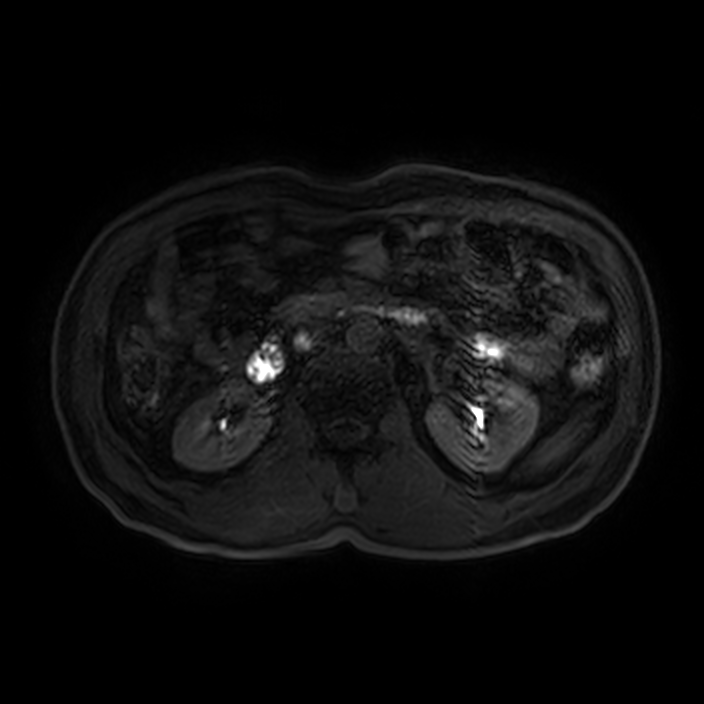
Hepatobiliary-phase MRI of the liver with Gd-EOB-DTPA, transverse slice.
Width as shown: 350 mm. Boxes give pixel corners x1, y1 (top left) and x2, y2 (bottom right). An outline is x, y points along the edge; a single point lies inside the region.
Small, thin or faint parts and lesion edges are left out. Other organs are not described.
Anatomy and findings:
- Spleen: outline 568,424 575,424 577,426 577,435 573,443 569,446 569,449 564,451 555,460 555,463 547,467 542,467 535,475 528,475 524,471 524,464 548,440 551,440
- Right paraspinal muscle group (erector spinae): outline 302,456 312,466 337,462 341,468 337,491 325,492 333,504 325,519 291,533 256,537 212,527 190,513 190,502 243,492 270,470
- Left paraspinal muscle group (erector spinae): outline 384,458 411,460 441,478 450,490 482,502 501,504 507,513 499,523 483,531 453,539 406,539 376,531 362,521 368,496 358,485 358,464